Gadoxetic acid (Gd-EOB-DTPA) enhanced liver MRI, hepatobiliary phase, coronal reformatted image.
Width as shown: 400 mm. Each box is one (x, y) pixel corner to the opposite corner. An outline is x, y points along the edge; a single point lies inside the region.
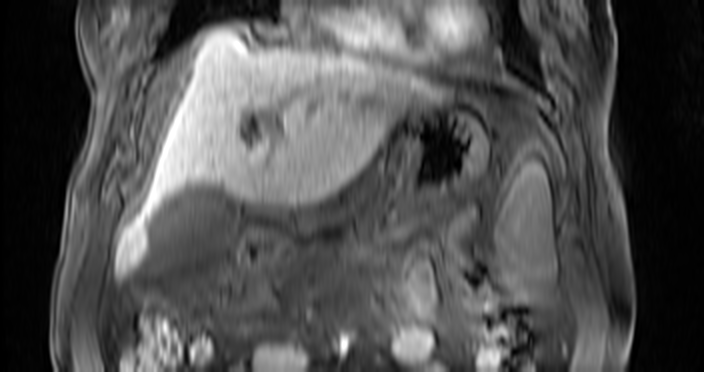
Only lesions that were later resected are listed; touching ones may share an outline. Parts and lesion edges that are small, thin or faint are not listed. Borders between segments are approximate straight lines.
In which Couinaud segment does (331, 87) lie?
Segment II.
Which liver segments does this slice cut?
Segments II, III, IV and V.